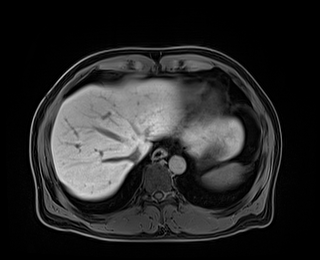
Gadoxetic acid (Gd-EOB-DTPA) enhanced liver MRI, hepatobiliary phase, transverse slice.
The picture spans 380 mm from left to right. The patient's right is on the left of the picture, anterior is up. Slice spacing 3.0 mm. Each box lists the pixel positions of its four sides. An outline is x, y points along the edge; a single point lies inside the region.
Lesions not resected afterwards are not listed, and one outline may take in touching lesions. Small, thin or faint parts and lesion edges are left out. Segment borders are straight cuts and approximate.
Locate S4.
Outline (140, 78) (147, 78) (145, 140) (138, 141) (134, 148) (64, 101) (84, 87) (117, 87) (125, 82).
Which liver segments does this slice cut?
S1, S2, S4, S7 and S8.
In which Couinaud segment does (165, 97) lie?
S2.